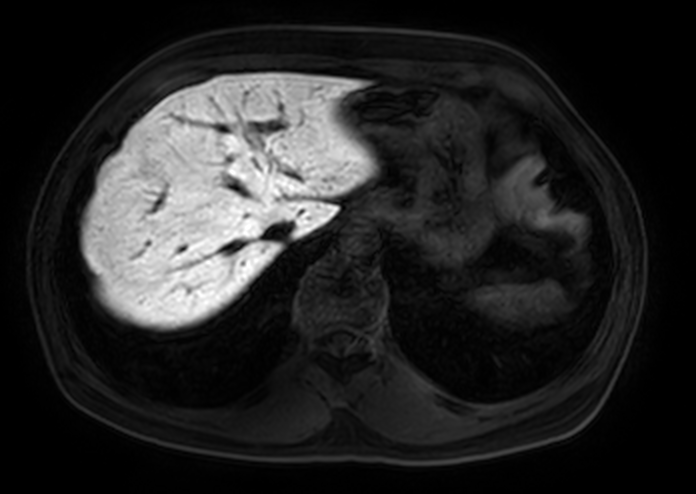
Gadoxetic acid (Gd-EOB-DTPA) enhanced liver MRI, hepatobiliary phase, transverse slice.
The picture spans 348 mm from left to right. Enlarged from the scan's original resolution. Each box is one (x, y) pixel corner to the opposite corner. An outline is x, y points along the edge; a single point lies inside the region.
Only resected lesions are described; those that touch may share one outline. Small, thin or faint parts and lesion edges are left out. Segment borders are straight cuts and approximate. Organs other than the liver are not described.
{"segment I (caudate lobe)": "outline 286,198 315,200 339,206 343,208 343,211 340,211 317,231 312,231 309,235 294,241 292,234 296,222 282,219 278,213 280,202", "segment II (left lateral section, superior)": "outline 256,74 333,76 367,82 350,89 341,98 335,114 365,134 375,156 373,173 361,189 323,201 286,197 276,205 228,77", "segment IV (left medial section)": "outline 220,78 229,78 281,219 166,101 186,88", "segment VII (right posterior section, superior)": "outline 256,238 285,247 247,287 201,321 177,327 130,325 116,319 98,295", "segment VIII (right anterior section, superior)": "outline 164,100 279,219 261,237 98,291 96,276 84,255 86,210 98,193 104,166 124,153 132,126"}
This slice passes through no resected lesion.